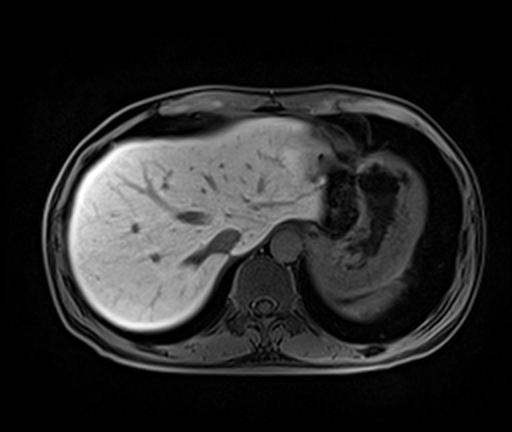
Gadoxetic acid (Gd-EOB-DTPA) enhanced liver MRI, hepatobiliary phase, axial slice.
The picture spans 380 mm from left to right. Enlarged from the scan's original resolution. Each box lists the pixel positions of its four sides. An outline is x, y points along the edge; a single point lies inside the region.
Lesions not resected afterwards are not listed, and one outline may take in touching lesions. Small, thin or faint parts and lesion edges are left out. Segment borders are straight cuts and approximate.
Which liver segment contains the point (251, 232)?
Segment I.
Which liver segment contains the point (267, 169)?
Segment II.
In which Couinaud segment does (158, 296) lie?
Segment VII.
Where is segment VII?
Outline (198, 252) (223, 254) (225, 261) (201, 305) (185, 319) (167, 327) (130, 329) (118, 325) (102, 315) (88, 301) (80, 287) (80, 284).
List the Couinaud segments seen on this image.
Segments I, II, IV, VII and VIII.